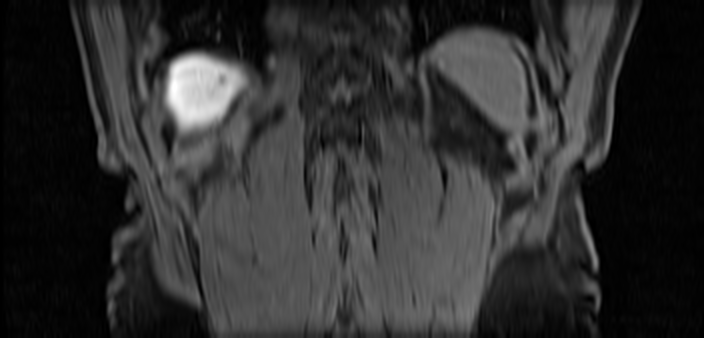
Hepatobiliary-phase MRI of the liver with Gd-EOB-DTPA, coronal reconstruction from the axial series.
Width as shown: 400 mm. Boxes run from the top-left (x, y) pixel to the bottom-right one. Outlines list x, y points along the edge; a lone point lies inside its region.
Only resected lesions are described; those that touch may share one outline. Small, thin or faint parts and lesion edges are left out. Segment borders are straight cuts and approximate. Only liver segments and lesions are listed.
Segment VI (right posterior section, inferior) lies at (178, 121) to (207, 131). Segment VII (right posterior section, superior) lies at (164, 53) to (245, 121).